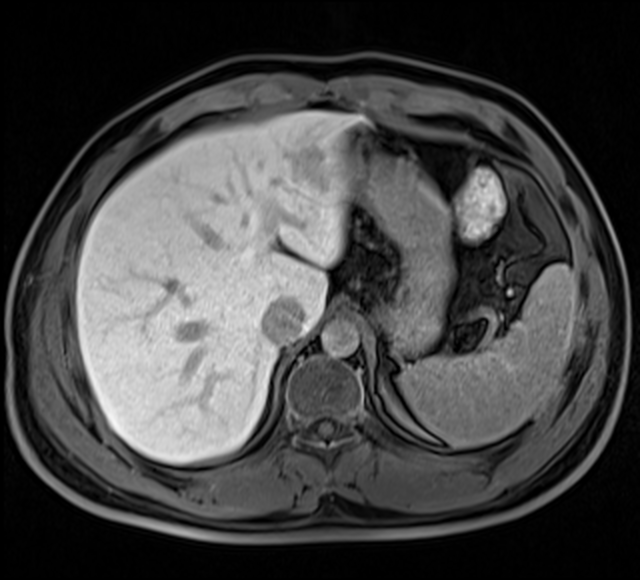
Hepatobiliary-phase MRI of the liver with Gd-EOB-DTPA, transverse slice.
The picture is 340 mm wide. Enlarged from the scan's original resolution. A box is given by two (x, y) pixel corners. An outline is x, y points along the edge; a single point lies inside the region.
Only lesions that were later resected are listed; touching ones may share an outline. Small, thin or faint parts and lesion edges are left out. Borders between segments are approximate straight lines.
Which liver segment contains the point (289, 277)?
Segment I.
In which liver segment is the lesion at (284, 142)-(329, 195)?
Segment II.
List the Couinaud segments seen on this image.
Segments I, II, IV, VII and VIII.
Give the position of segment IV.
Outline (262, 122) (267, 128) (279, 210) (277, 253) (269, 258) (265, 277) (136, 173) (138, 168) (188, 136).
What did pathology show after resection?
Hepatocellular carcinoma.